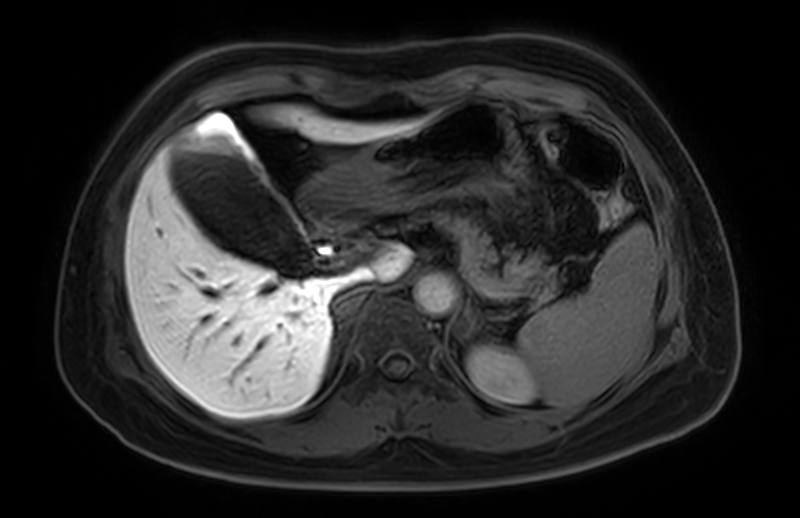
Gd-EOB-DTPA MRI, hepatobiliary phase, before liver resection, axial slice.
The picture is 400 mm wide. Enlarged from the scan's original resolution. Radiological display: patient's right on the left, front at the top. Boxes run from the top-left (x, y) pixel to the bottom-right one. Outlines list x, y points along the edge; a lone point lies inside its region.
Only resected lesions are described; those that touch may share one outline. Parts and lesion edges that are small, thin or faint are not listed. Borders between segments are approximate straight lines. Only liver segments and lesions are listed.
Segment I occupies outline 398,246 400,248 405,248 409,252 409,263 397,277 393,279 372,277 371,279 346,281 345,283 340,281 358,268 371,268 384,254 387,254 392,248 397,248. Segment III occupies outline 286,108 305,108 330,120 356,124 397,124 423,118 440,108 443,113 405,133 361,143 332,143 316,141 290,125 286,121. Segment V lies at outline 160,156 175,199 199,233 218,250 271,272 268,292 288,282 330,278 339,280 339,287 331,295 317,297 222,295 183,303 130,303 124,267 128,218 144,172. Segment VI lies at outline 222,296 329,296 331,335 327,353 317,387 303,403 281,413 230,417 198,403 158,367 140,337 132,304 183,304.
No lesion that was later resected is cut by this slice.